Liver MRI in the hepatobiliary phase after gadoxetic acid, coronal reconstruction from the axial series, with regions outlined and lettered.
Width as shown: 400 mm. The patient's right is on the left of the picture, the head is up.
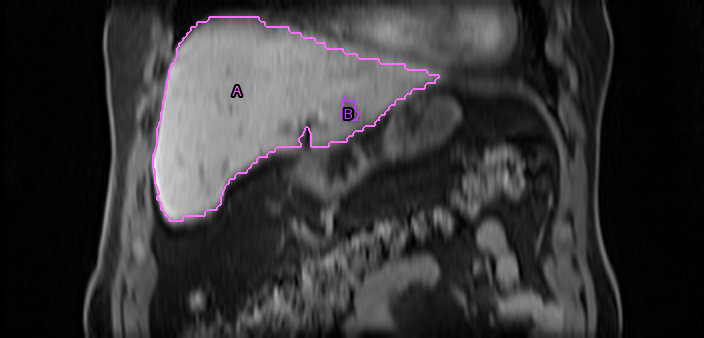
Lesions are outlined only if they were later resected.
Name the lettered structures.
A: liver
B: liver lesion (later resected)